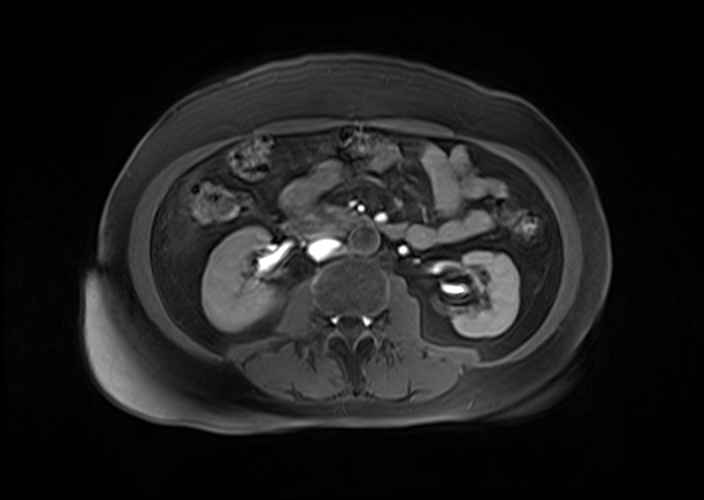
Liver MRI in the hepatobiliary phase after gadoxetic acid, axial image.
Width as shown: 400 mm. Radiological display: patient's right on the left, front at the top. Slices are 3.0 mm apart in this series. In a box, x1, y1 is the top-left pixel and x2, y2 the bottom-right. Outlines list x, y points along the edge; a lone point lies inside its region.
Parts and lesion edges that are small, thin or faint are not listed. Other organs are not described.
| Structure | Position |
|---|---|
| right paraspinal muscle group | x1=248 y1=342 x2=345 y2=399 |
| left paraspinal muscle group | x1=366 y1=340 x2=459 y2=399 |